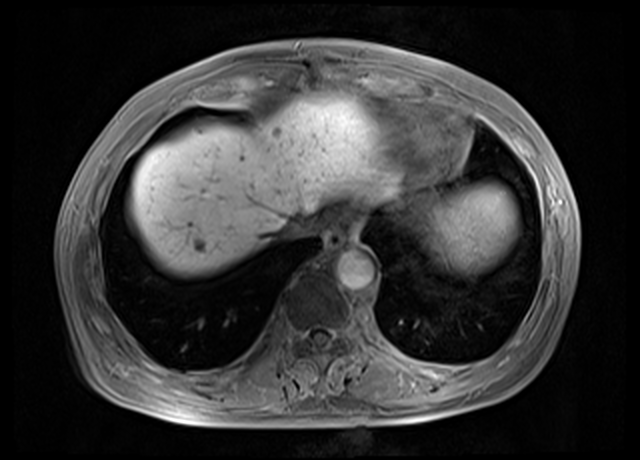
Preoperative liver MRI, hepatobiliary phase (gadoxetate), axial image.
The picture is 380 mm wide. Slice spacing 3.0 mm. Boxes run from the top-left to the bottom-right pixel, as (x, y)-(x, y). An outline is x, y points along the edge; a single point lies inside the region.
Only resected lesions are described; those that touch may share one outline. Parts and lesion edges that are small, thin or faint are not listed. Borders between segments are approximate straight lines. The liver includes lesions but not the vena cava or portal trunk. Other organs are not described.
The liver lies at outline (308, 98) (351, 100) (373, 120) (375, 137) (369, 159) (378, 170) (399, 176) (395, 193) (377, 201) (355, 193) (330, 195) (313, 209) (300, 207) (284, 215) (283, 223) (264, 233) (257, 247) (215, 269) (182, 273) (166, 267) (152, 253) (134, 217) (134, 176) (144, 156) (160, 144) (210, 126) (259, 128) (284, 108).
No resected lesion lies on this slice.